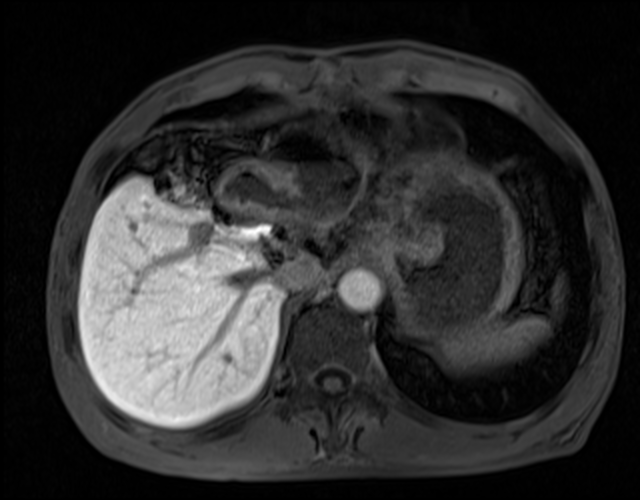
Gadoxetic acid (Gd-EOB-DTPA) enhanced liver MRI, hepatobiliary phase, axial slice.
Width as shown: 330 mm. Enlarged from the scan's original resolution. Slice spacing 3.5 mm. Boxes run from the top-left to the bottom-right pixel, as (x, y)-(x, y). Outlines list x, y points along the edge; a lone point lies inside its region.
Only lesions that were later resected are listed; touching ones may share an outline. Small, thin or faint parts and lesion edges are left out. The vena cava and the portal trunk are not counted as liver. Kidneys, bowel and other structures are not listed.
The liver lies at outline (128, 172) (151, 178) (158, 190) (169, 190) (176, 180) (181, 180) (211, 210) (216, 222) (223, 222) (253, 240) (267, 260) (271, 283) (283, 292) (263, 383) (245, 401) (191, 429) (152, 425) (118, 411) (98, 389) (78, 335) (78, 280) (90, 220) (110, 188). Spleen: outline (520, 318) (545, 320) (549, 324) (549, 333) (537, 345) (507, 361) (493, 365) (454, 363) (438, 347) (442, 340) (450, 338) (461, 340) (475, 338) (476, 334) (499, 332).